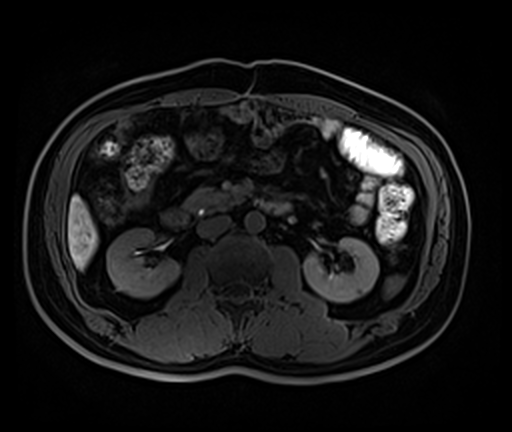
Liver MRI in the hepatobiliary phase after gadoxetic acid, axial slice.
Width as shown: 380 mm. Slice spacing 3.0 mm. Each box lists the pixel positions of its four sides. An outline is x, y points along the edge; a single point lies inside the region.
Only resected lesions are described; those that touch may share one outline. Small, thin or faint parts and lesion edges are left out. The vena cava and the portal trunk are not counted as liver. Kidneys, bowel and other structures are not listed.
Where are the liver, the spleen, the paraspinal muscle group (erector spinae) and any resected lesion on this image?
The liver occupies outline (74, 196) (83, 202) (95, 230) (95, 247) (83, 267) (78, 267) (74, 263) (68, 241) (68, 214). The spleen lies at outline (386, 276) (401, 276) (403, 278) (403, 285) (401, 286) (401, 289) (398, 289) (391, 297) (386, 297) (384, 295) (384, 280) (386, 279). The right paraspinal muscle group (erector spinae) lies at outline (206, 292) (211, 294) (217, 311) (231, 322) (229, 345) (215, 355) (194, 355) (193, 359) (158, 359) (146, 353) (136, 339) (136, 328) (154, 316) (167, 316) (185, 310). The left paraspinal muscle group (erector spinae) is seen at outline (274, 300) (345, 324) (347, 345) (339, 353) (319, 359) (298, 359) (291, 351) (281, 357) (262, 357) (254, 353) (246, 339) (246, 324) (250, 316) (263, 312).